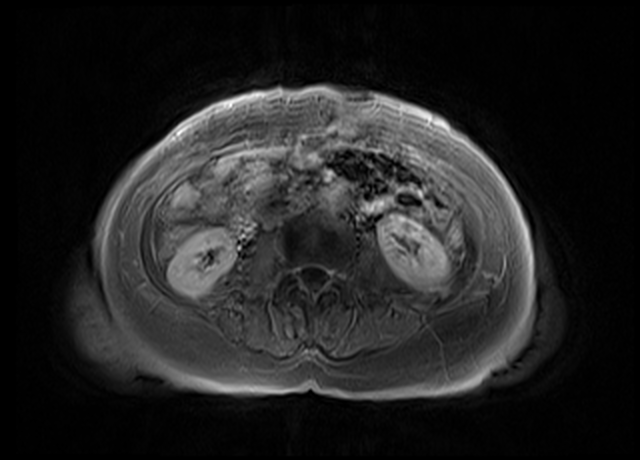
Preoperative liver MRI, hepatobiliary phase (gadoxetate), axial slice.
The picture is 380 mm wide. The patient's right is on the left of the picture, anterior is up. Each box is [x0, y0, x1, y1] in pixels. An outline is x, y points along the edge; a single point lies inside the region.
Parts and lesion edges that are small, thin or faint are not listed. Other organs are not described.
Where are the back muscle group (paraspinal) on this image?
The right back muscle group (paraspinal) is seen at (245, 320). The left back muscle group (paraspinal) is seen at [320, 300, 421, 357].